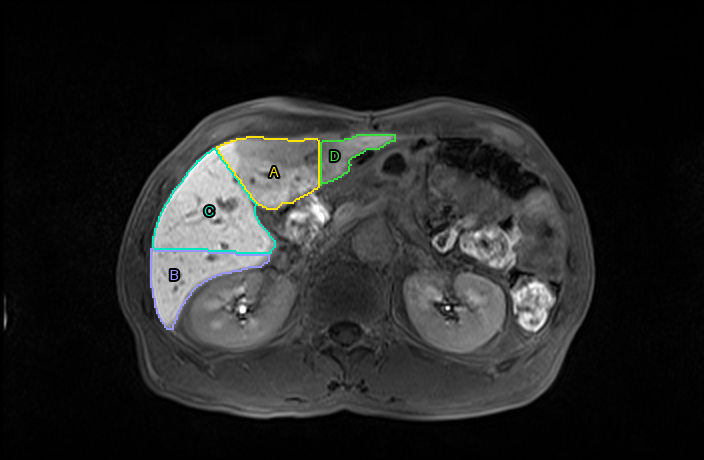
Hepatobiliary-phase MRI of the liver with Gd-EOB-DTPA, axial image, with lettered outlines.
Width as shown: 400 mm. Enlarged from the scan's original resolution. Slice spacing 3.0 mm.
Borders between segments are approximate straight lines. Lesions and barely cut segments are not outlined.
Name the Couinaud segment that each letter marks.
A: segment IV
B: segment VI
C: segment V
D: segment III